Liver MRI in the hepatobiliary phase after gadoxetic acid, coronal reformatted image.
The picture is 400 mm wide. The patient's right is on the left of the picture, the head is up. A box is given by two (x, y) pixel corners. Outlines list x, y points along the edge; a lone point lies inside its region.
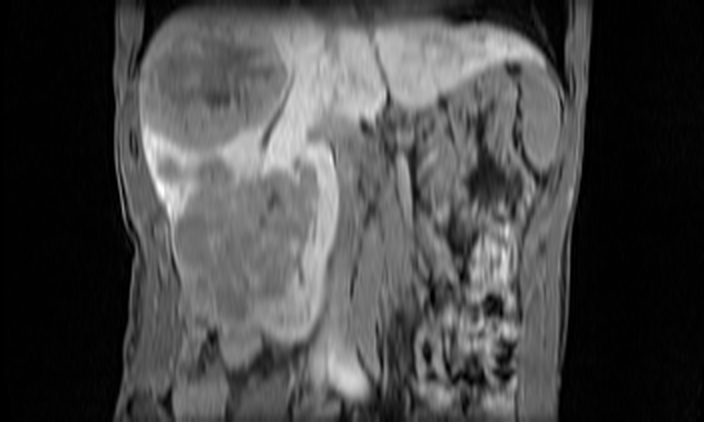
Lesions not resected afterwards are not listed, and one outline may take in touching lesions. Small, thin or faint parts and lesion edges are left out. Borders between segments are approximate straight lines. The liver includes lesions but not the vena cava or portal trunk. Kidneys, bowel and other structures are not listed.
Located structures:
- Liver: outline (221, 5) (304, 16) (334, 57) (347, 26) (360, 26) (375, 53) (393, 37) (450, 37) (543, 54) (545, 67) (503, 57) (431, 104) (396, 104) (384, 78) (376, 120) (343, 126) (329, 115) (307, 133) (311, 148) (322, 137) (331, 149) (341, 214) (319, 320) (302, 342) (273, 342) (268, 326) (189, 326) (180, 309) (138, 91) (156, 33)
- Spleen: (522, 69)-(559, 168)
- Hepatic lesion: (144, 11)-(317, 321); lying in segments V, VI and VII; measuring 180 mm on this slice; darker than the surrounding parenchyma